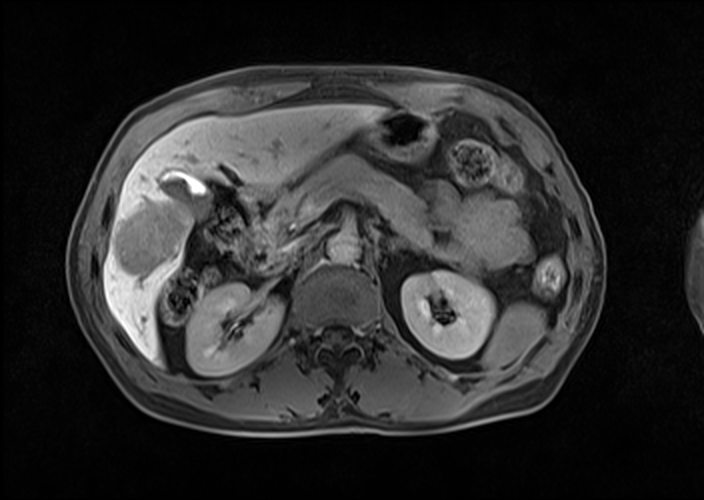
Gd-EOB-DTPA MRI, hepatobiliary phase, before liver resection, transverse slice.
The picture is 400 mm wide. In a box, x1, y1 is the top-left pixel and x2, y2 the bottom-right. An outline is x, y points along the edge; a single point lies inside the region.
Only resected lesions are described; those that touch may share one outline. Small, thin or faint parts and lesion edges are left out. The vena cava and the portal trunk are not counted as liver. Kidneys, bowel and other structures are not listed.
Located structures:
- Liver: outline 312,104 377,104 385,106 385,113 314,155 313,163 273,193 248,187 229,165 162,169 155,176 195,219 179,267 157,292 153,315 163,365 152,365 112,317 102,277 128,172 150,144 188,120 241,118
- Spleen: x1=486 y1=306 x2=541 y2=365
- Right paraspinal musculature: x1=212 y1=360 x2=329 y2=417
- Left paraspinal musculature: x1=344 y1=354 x2=457 y2=419
- Lesion: x1=114 y1=200 x2=183 y2=277; measuring 49 mm on this slice; hypointense to the surrounding liver